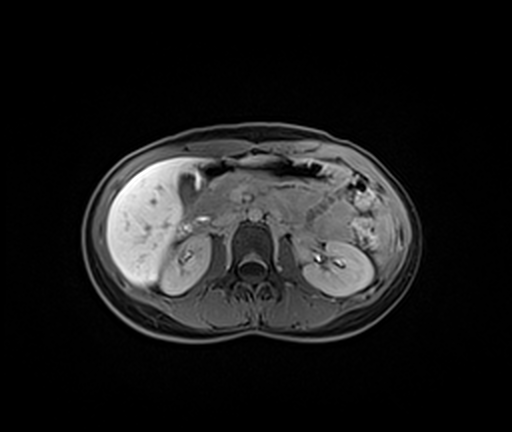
Hepatobiliary-phase MRI of the liver with Gd-EOB-DTPA, axial slice.
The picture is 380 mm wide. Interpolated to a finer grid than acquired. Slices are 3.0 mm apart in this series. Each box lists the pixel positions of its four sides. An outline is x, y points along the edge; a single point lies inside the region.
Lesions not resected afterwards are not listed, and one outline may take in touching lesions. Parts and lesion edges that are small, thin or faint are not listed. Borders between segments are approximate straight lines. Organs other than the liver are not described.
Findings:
- Segment V (right anterior section, inferior): outline (166, 160) (181, 160) (183, 164) (183, 169) (177, 176) (177, 195) (181, 204) (181, 215) (177, 225) (108, 227) (110, 208) (120, 190) (142, 170)
- Segment VI (right posterior section, inferior): outline (108, 228) (173, 228) (173, 237) (165, 248) (153, 281) (134, 283) (122, 273) (108, 247)
No lesion that was later resected is cut by this slice.